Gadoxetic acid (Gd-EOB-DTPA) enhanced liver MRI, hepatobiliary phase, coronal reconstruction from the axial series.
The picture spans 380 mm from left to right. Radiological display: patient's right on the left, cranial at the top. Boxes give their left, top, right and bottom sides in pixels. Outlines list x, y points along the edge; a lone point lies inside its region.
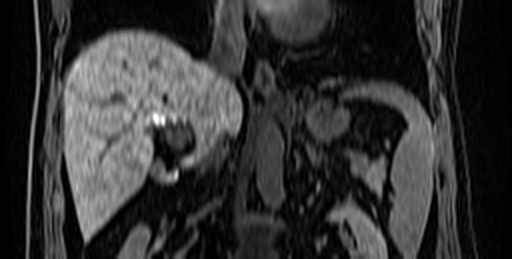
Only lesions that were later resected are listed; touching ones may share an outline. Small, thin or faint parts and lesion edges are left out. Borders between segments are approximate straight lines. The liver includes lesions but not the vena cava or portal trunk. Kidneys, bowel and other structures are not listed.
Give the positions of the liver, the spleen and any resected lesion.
Liver: outline (121, 28) (144, 28) (172, 40) (193, 61) (207, 65) (217, 81) (230, 81) (235, 86) (243, 112) (235, 136) (224, 133) (214, 145) (200, 144) (192, 120) (180, 116) (151, 120) (147, 126) (151, 160) (139, 189) (86, 241) (64, 152) (64, 90) (82, 49). The spleen is seen at outline (357, 85) (400, 85) (425, 110) (431, 130) (431, 189) (417, 258) (404, 258) (392, 237) (396, 201) (392, 175) (398, 146) (408, 128) (406, 114) (378, 96) (344, 95).
No resected lesion lies on this slice.